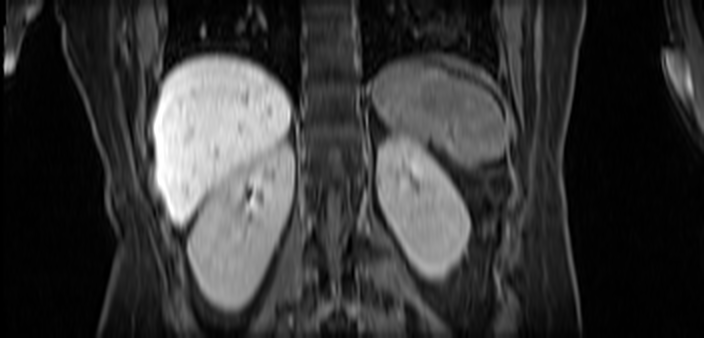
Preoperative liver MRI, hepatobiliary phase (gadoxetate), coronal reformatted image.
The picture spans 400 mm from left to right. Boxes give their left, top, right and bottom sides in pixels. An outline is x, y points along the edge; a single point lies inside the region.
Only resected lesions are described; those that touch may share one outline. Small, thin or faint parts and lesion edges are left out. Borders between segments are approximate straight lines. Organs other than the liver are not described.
Segment VI is seen at outline (152, 132) (285, 132) (285, 135) (274, 152) (267, 152) (265, 157) (249, 157) (226, 179) (218, 179) (217, 188) (205, 191) (185, 225) (175, 226) (152, 178) (156, 157). Segment VII: outline (201, 53) (230, 53) (233, 58) (246, 58) (249, 63) (258, 63) (271, 79) (276, 79) (291, 107) (287, 130) (152, 131) (156, 101) (170, 70) (175, 63) (182, 63) (185, 58) (198, 58).